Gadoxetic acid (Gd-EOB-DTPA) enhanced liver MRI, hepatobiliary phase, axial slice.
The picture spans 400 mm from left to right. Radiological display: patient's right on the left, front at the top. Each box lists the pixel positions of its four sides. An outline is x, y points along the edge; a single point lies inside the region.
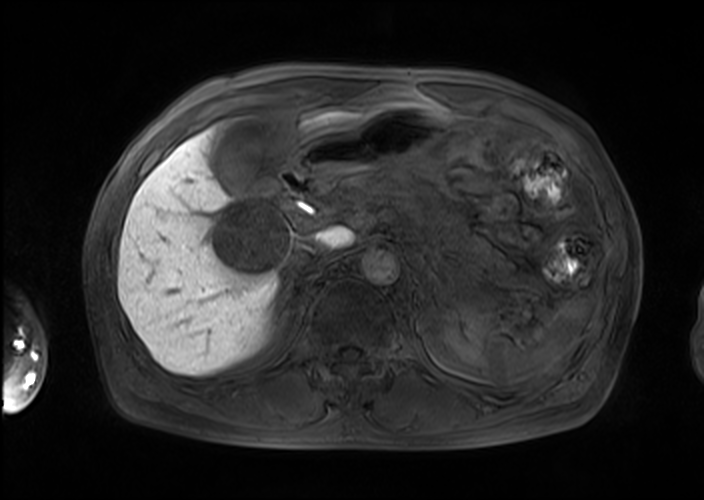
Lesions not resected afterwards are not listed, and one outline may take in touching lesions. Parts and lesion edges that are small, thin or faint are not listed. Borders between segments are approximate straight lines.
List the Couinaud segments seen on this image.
Couinaud segments I, V and VI.
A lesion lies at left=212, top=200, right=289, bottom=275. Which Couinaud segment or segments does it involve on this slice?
Couinaud segment V.
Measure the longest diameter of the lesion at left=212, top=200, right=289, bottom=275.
About 46 mm.
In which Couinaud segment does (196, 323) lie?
Couinaud segment VI.
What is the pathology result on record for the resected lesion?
Hepatocellular carcinoma.